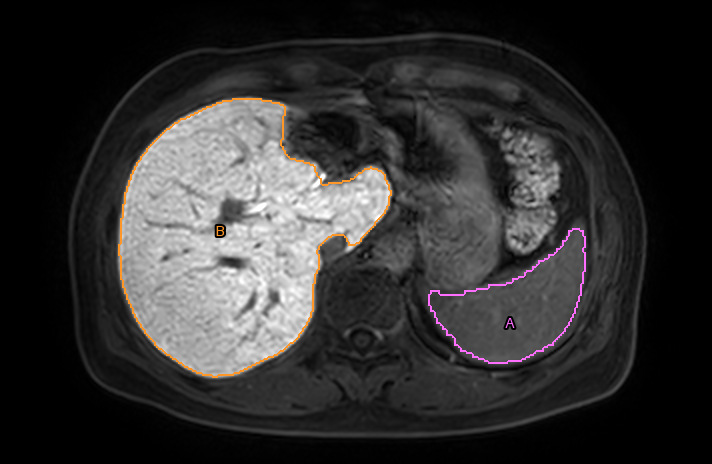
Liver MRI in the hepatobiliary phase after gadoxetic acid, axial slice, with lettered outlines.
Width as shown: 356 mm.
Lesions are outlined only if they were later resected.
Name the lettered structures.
A: spleen
B: liver